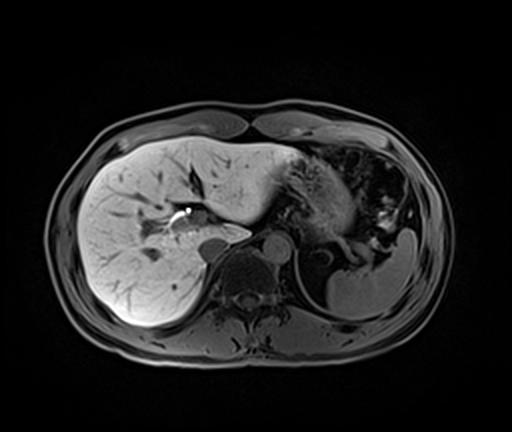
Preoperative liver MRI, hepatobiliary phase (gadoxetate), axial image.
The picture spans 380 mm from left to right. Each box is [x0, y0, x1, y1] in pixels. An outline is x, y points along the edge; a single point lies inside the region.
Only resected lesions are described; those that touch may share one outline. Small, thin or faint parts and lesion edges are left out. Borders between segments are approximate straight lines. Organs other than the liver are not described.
{"segment 1": "outline 224,222 241,224 249,230 249,237 235,243 226,243 223,239 200,239 200,228", "segment 3": "outline 196,136 228,144 281,144 299,150 303,157 290,161 275,172 267,197 253,219 245,223 236,223 220,215 206,201 204,184 196,171", "segment 4": "outline 184,136 195,138 195,169 189,170 189,185 197,199 174,201 168,205 153,187 118,158 144,144", "segment 7": "outline 84,252 197,252 205,265 199,274 199,291 191,305 179,317 157,325 138,325 122,319 92,291 82,261", "segment 8": "outline 114,160 119,160 167,202 173,218 171,225 174,228 195,230 199,234 201,243 195,253 80,251 78,214 82,200 96,174"}